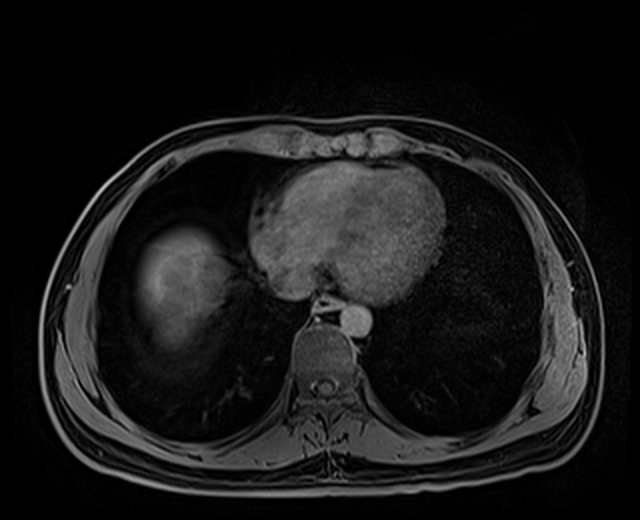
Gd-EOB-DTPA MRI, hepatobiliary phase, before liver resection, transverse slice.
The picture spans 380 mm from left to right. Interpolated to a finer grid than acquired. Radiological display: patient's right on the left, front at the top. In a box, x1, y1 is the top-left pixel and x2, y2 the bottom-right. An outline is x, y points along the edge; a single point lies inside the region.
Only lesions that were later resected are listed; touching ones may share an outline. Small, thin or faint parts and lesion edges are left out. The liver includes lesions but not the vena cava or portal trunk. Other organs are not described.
Liver: x1=144 y1=236 x2=231 y2=345. Hepatic lesion: x1=158 y1=256 x2=231 y2=345, measuring 59 mm on this slice.